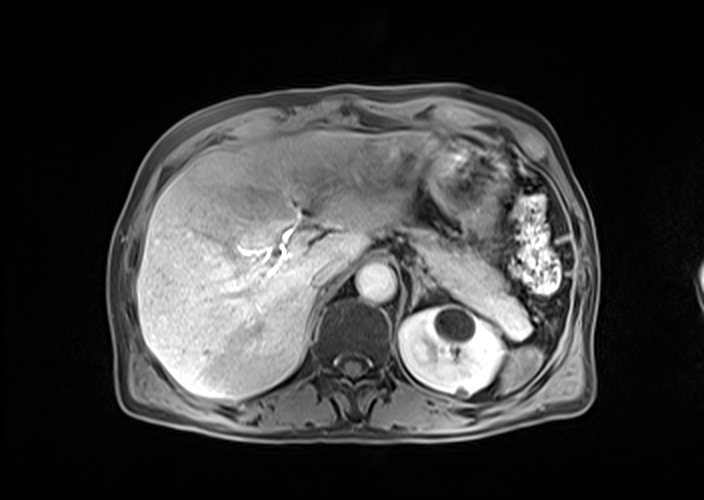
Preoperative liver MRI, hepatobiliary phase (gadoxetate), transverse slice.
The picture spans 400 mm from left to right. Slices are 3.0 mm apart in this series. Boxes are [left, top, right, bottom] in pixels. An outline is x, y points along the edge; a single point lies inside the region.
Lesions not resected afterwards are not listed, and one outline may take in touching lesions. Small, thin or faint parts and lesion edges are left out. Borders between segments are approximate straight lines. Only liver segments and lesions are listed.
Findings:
- Segment I: [308, 232, 367, 269]
- Segment III: [300, 132, 431, 235]
- Segment IV: outline 282,138 301,138 311,197 299,206 297,219 275,233 258,227 178,181 188,166 210,152 237,152
- Segment VI: outline 306,282 309,282 313,295 305,316 297,363 277,383 245,397 216,397 190,391 158,359 142,331 144,322
- Segment VIII: outline 176,180 269,232 272,244 302,262 309,262 315,270 311,279 140,323 138,278 150,220 160,196
This slice passes through no resected lesion.